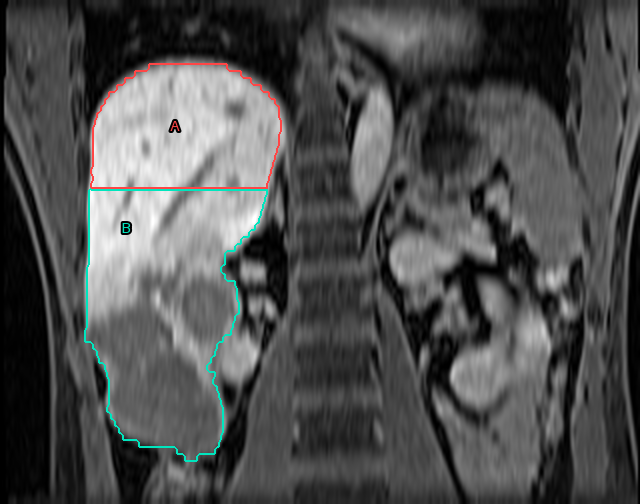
Liver MRI in the hepatobiliary phase after gadoxetic acid, coronal reconstruction from the axial series, with regions outlined and lettered.
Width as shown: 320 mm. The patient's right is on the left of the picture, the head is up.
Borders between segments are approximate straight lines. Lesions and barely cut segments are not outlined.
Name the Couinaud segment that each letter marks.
A: segment VII
B: segment VI